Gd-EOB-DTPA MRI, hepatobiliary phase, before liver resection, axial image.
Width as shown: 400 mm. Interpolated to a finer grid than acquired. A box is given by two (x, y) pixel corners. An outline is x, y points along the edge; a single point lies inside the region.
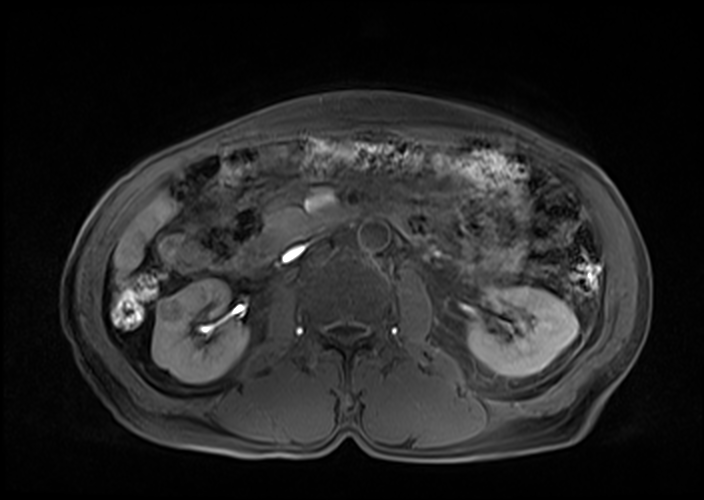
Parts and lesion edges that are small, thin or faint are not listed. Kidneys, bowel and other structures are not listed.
The right back muscle group (paraspinal) occupies (218, 362)-(339, 441). The left back muscle group (paraspinal) is seen at (356, 358)-(485, 447).